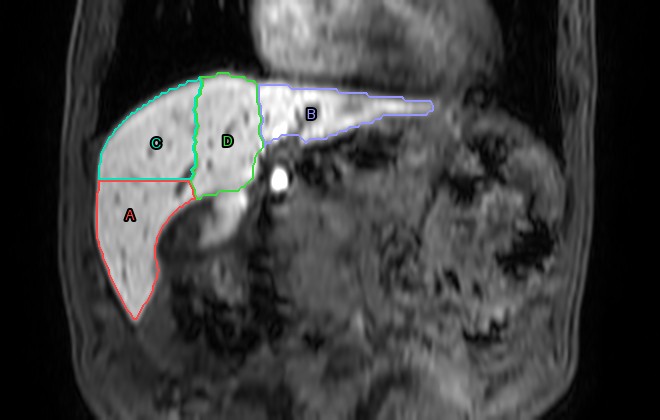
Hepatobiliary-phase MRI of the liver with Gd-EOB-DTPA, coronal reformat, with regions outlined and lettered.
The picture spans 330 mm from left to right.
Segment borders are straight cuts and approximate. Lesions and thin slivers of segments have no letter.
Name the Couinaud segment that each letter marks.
A: segment V
B: segment II
C: segment VIII
D: segment IV